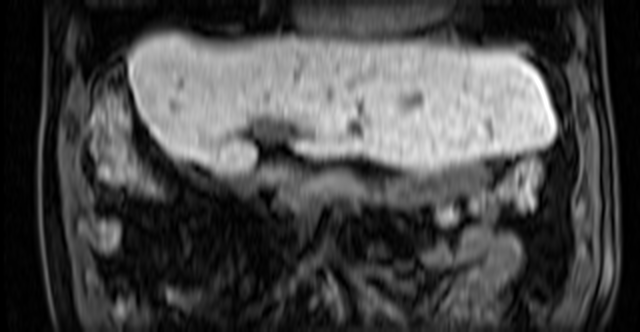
Preoperative liver MRI, hepatobiliary phase (gadoxetate), coronal reconstruction from the axial series.
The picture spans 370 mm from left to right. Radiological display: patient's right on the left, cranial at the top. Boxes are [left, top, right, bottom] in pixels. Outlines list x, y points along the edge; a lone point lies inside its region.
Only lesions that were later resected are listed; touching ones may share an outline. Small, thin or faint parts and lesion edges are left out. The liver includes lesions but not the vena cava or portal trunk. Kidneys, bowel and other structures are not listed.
Findings:
- Liver: outline 159,31 178,31 191,42 304,36 307,42 441,42 463,52 516,52 539,73 557,128 537,149 480,155 440,170 405,170 373,155 301,155 286,133 288,118 251,118 235,138 251,141 253,169 209,170 166,149 134,97 130,58 138,42
No resected lesion lies on this slice.